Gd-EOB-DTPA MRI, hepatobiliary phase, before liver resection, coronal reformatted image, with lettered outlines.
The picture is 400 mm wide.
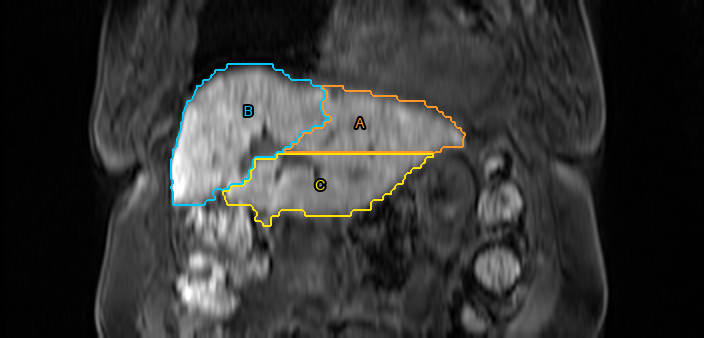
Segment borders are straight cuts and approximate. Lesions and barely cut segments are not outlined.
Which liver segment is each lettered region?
A: segment II
B: segment IV
C: segment III